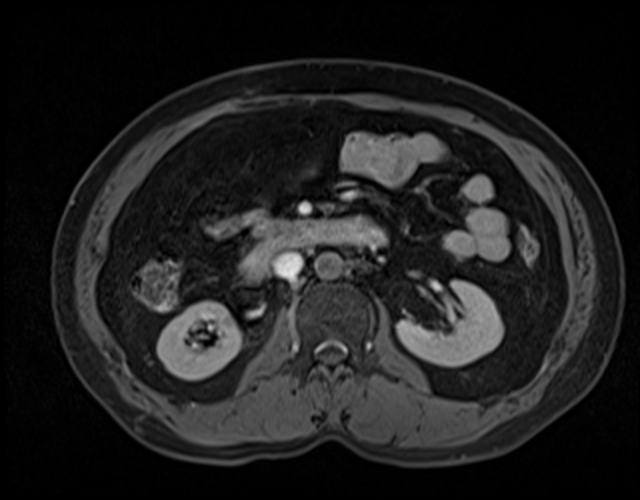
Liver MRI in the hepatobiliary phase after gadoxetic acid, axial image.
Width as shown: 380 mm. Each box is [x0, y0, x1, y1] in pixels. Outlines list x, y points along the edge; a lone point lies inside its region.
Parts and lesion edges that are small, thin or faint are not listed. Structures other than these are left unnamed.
Anatomy and findings:
- Right paraspinal musculature: outline 288,374 293,374 298,384 319,380 327,396 325,409 309,418 315,425 303,435 210,443 188,437 174,421 184,408 229,404
- Left paraspinal musculature: outline 374,376 381,376 400,388 444,404 473,402 479,408 479,427 471,435 434,443 431,447 398,447 393,441 362,441 346,427 350,416 345,411 336,417 334,394 348,380 367,384